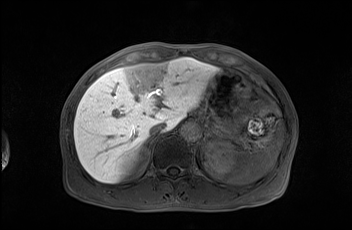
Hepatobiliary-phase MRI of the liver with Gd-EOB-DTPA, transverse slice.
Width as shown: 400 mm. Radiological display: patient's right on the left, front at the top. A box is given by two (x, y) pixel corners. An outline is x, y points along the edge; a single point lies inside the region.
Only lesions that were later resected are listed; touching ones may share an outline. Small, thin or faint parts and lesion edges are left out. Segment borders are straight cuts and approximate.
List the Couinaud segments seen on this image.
Segments I, II, IV, VII and VIII.
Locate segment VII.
Outline (143, 132) (147, 132) (145, 141) (137, 150) (130, 163) (122, 171) (119, 178) (112, 182) (103, 182) (90, 175) (80, 163) (74, 147) (74, 143) (108, 139) (110, 137).
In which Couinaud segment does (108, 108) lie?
Segment VIII.